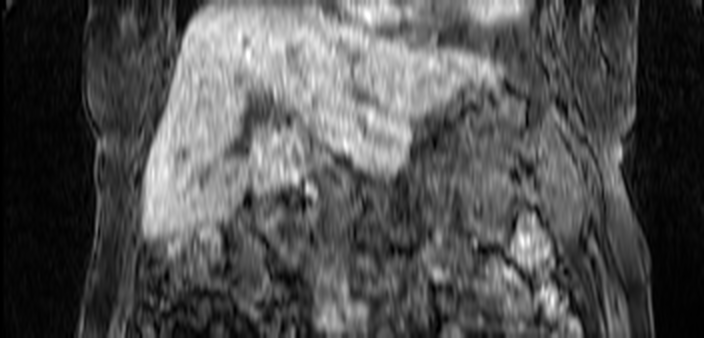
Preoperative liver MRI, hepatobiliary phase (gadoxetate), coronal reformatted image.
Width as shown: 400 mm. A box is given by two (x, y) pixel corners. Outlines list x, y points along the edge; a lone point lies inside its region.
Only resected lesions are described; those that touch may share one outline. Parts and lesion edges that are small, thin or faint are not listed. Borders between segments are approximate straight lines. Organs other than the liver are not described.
Segment I lies at outline (317, 95) (355, 95) (373, 116) (394, 121) (397, 127) (408, 121) (413, 128) (409, 157) (399, 172) (391, 173) (388, 179) (363, 179) (346, 157) (327, 152) (306, 120) (306, 112) (316, 109). Segment II: (322, 21)-(505, 94). Segment III is seen at outline (360, 95) (455, 95) (455, 98) (449, 99) (440, 110) (433, 110) (425, 120) (407, 120) (404, 126) (397, 126) (394, 120) (373, 115). Segment IV is seen at outline (284, 0) (291, 0) (292, 5) (312, 5) (319, 11) (321, 30) (341, 43) (337, 51) (351, 85) (349, 94) (317, 94) (315, 105) (300, 98) (302, 70) (294, 43) (300, 40) (302, 27). Segment V is seen at (144, 116)-(305, 242). Segment VIII occupies (162, 0)-(307, 116).
This slice passes through no resected lesion.